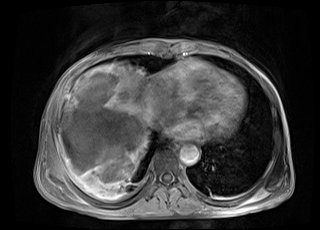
Gadoxetic acid (Gd-EOB-DTPA) enhanced liver MRI, hepatobiliary phase: 7 axial images, cranial to caudal.
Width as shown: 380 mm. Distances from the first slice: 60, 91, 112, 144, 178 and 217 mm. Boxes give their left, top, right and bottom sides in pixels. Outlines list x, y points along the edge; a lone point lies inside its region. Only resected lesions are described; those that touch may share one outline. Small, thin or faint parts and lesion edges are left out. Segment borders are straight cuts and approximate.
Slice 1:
Seen here: Couinaud segments VII and VIII. Liver lesion at left=57, top=63, right=150, bottom=198, lying in Couinaud segment VII, partly also Couinaud segment VIII, longest diameter 164 mm here.
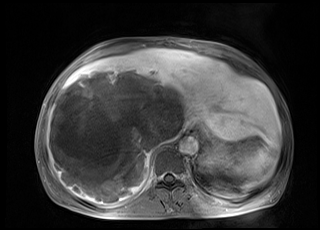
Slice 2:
Seen here: the liver. Liver lesion at left=48, top=69, right=184, bottom=203, longest diameter 176 mm here, hypointense relative to the liver.
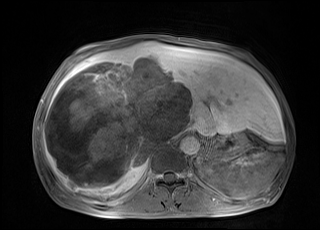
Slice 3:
Seen here: the liver. Liver lesion at left=44, top=55, right=193, bottom=190, 187 mm across on this slice, hypointense relative to the liver.
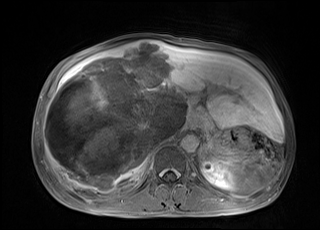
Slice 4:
Seen here: the liver. Liver lesion at left=44, top=41, right=188, bottom=191, 192 mm across on this slice, hypointense relative to the liver.
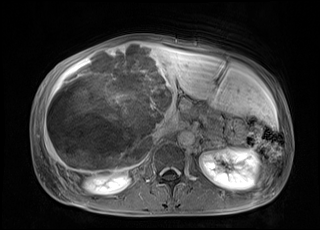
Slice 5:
Seen here: the liver. Liver lesion at left=46, top=42, right=173, bottom=176, 174 mm across on this slice, hypointense to the surrounding liver.
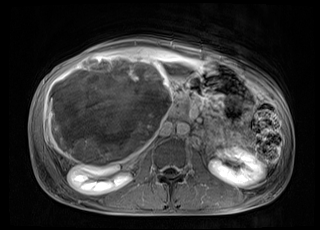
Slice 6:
Seen here: the liver. Liver lesion at left=47, top=56, right=171, bottom=166, 151 mm across on this slice, hypointense relative to the liver.
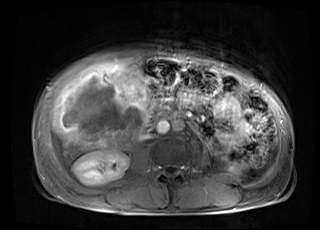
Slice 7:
Seen here: Couinaud segments V and VI. Liver lesion at left=62, top=62, right=152, bottom=148, located in Couinaud segments V and VI, 116 mm across on this slice.
Overall: liver lesion, up to 192 mm across; later resected. Histology of the resected specimen: hepatic metastasis.